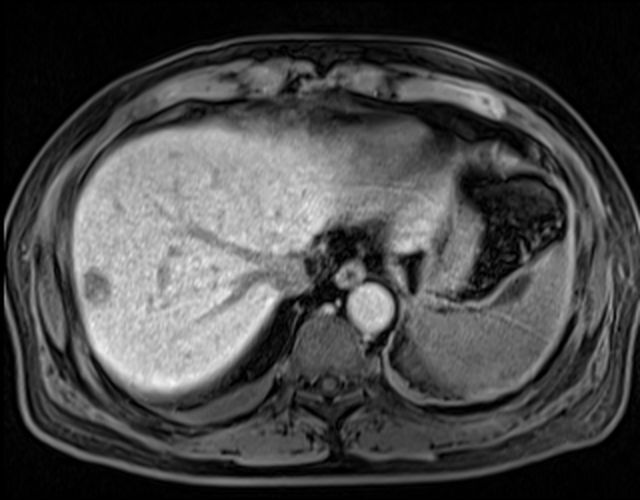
Gd-EOB-DTPA MRI, hepatobiliary phase, before liver resection, transverse slice.
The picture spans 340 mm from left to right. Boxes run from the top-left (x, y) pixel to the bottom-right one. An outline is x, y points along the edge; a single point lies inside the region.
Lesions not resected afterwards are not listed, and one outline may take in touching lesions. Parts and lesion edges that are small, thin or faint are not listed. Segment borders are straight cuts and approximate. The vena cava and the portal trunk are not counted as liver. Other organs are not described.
The liver lies at (74, 124) to (363, 391) and (388, 178) to (449, 253). The spleen is seen at outline 556,246 565,250 569,264 567,305 537,363 517,383 493,395 464,395 448,387 414,343 410,333 414,314 418,310 434,316 481,312 521,296 536,266. The hepatic lesion occupies (82, 266) to (115, 309), located in S7, extending into S8, measuring 25 mm on this slice, hypointense to the surrounding liver.